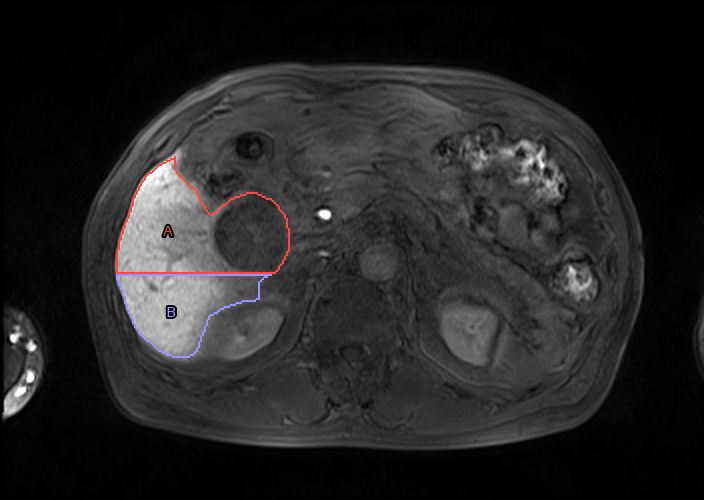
Gd-EOB-DTPA MRI, hepatobiliary phase, before liver resection, transverse slice, with lettered outlines.
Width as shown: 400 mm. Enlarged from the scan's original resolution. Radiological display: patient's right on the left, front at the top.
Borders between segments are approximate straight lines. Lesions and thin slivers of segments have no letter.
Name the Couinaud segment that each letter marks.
A: segment V
B: segment VI